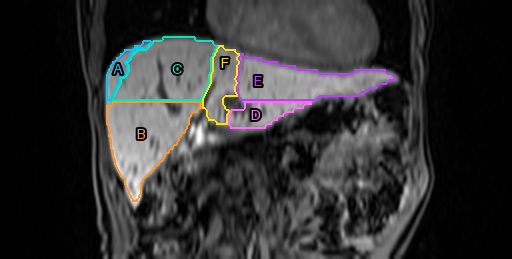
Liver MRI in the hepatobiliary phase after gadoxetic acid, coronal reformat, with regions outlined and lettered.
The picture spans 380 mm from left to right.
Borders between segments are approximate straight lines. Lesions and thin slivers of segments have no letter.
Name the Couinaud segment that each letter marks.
A: segment VII
B: segment V
C: segment VIII
D: segment III
E: segment II
F: segment IV